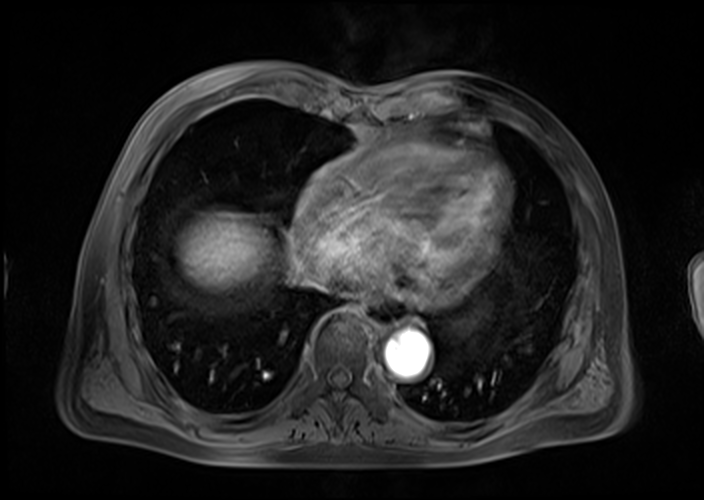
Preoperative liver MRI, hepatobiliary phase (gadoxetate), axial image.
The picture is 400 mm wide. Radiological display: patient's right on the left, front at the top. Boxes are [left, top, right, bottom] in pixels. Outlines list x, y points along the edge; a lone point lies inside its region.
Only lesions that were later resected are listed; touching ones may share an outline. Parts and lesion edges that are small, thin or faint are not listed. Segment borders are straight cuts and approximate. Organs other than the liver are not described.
Segment IV (left medial section) is seen at outline 220,212 243,212 247,216 248,220 253,220 263,230 263,241 259,237 252,235 249,229 242,227 237,221 234,221 231,217 222,215. Segment VIII (right anterior section, superior): outline 216,212 231,218 263,242 263,255 249,277 227,289 208,289 196,283 182,269 178,255 180,238 204,216.
No lesion that was later resected is cut by this slice.